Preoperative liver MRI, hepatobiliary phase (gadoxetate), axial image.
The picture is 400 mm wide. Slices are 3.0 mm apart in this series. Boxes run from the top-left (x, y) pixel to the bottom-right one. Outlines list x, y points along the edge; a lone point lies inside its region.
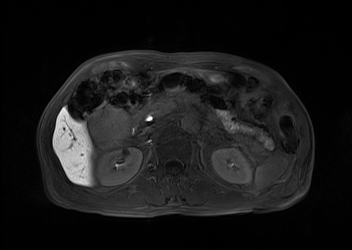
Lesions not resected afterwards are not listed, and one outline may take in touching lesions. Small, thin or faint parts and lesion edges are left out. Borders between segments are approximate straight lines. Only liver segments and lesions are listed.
S5: outline 63,107 66,107 68,113 75,121 84,124 91,141 53,140 57,117 and outline 105,106 120,108 129,117 131,121 131,129 125,141 96,141 93,137 91,132 92,116 98,109. S6 lies at outline 53,141 91,142 92,150 90,164 92,183 90,185 75,183 68,177 59,157 53,148 and outline 96,142 124,142 123,142 120,145 119,145 118,146 102,146 101,145 100,145 99,144 98,144. The hepatic lesion lies at outline 105,106 122,109 129,119 129,129 124,141 114,146 107,146 98,143 91,132 91,119 93,114 98,109, in S5, measuring 48 mm on this slice, hypointense relative to the liver.